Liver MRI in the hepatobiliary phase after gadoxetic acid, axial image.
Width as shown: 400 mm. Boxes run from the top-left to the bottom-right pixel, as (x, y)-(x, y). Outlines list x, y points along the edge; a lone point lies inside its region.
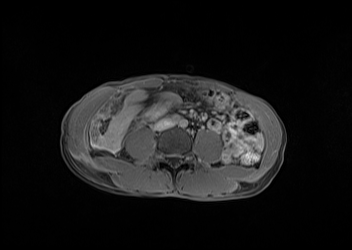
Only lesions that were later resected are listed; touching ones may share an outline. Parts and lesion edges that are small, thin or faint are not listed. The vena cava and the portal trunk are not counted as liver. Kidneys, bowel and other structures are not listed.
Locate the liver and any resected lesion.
Liver: (160, 110).